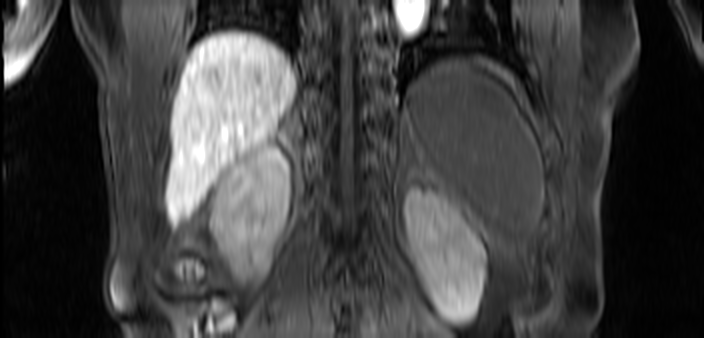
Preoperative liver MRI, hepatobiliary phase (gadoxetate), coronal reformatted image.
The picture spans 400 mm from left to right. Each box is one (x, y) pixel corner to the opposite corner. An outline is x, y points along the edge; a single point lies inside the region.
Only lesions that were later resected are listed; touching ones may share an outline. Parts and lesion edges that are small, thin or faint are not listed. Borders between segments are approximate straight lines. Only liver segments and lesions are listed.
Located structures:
- Segment 6: (199, 153)
- Segment 7: (235, 81)